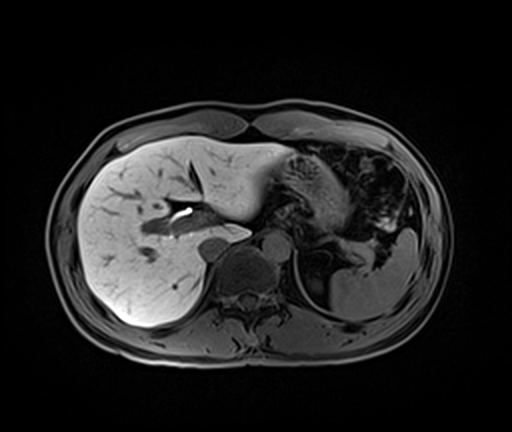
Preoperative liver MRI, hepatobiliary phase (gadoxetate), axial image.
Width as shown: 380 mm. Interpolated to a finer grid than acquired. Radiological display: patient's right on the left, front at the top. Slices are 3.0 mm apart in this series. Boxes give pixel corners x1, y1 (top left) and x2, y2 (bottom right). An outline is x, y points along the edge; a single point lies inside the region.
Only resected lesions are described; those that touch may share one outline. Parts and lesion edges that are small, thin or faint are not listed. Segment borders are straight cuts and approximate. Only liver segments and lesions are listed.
Located structures:
- S1: outline 226,222 235,222 247,228 251,233 233,243 221,237 200,239 198,235 200,230 218,224 225,224
- S3: outline 194,136 203,136 228,144 273,142 293,148 293,153 284,153 263,170 259,178 255,207 245,217 236,219 222,213 204,199 202,182 194,167
- S4: outline 178,136 193,136 193,165 189,166 189,181 197,190 199,199 160,197 118,159 144,144
- S5: outline 114,160 119,160 143,180 167,208 161,217 148,219 141,226 143,231 146,234 174,238 197,232 201,240 197,251 80,251 78,214 82,200 100,170
- S6: outline 82,252 197,252 205,262 201,291 191,307 177,319 155,325 134,325 116,315 116,312 92,291 86,279
No resected lesion lies on this slice.